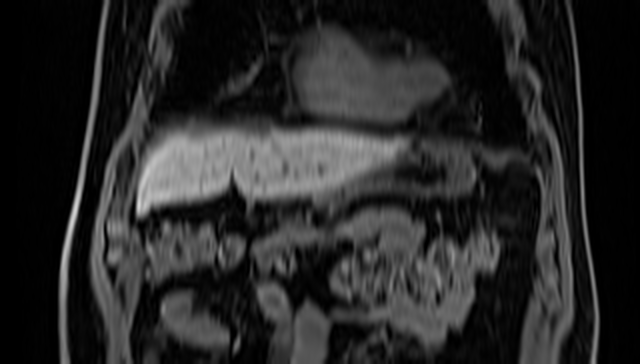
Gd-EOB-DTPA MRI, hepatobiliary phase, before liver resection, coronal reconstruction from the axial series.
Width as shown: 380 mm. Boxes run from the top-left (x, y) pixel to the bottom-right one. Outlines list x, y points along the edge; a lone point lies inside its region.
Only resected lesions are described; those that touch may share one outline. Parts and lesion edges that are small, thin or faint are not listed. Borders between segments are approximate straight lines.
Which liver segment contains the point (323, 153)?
Segment II.
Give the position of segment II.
Outline 309,126 340,126 342,131 364,131 367,137 403,137 405,145 390,161 363,171 352,181 234,180 255,162 270,155 281,131 307,131.
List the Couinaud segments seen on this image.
Segments II, III and IV.
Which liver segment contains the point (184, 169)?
Segment IV.
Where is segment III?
Outline 238,182 347,182 347,185 325,191 322,196 245,196.